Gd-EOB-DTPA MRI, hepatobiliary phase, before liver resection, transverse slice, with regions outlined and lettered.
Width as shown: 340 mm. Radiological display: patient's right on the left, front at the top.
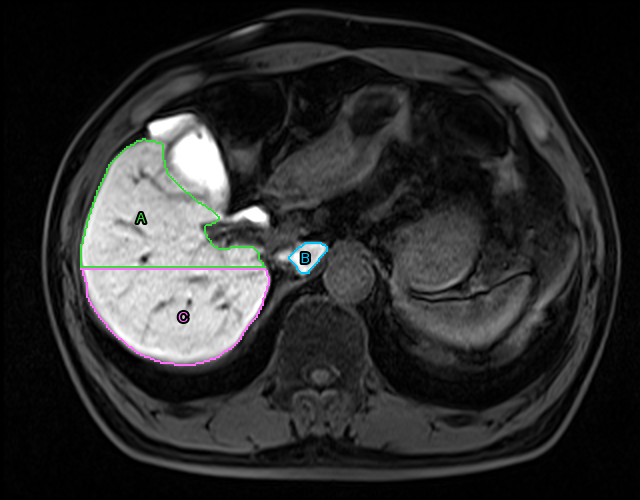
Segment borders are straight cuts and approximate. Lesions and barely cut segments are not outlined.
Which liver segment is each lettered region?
A: segment V (right anterior section, inferior)
B: segment I (caudate lobe)
C: segment VI (right posterior section, inferior)